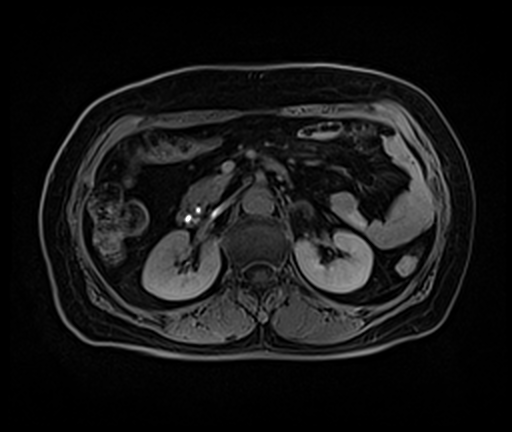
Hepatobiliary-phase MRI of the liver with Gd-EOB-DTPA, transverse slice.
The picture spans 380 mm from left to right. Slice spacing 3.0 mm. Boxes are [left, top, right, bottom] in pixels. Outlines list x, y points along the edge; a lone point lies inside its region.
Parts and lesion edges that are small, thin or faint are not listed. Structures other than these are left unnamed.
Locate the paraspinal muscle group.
The right paraspinal muscle group occupies outline 232,290 239,290 253,302 253,313 241,301 233,302 233,307 239,308 248,322 251,320 251,329 245,335 238,337 228,333 221,341 202,343 166,331 168,322 195,318. The left paraspinal muscle group occupies outline 290,286 318,312 328,316 357,316 361,320 359,329 333,341 304,341 280,333 272,323 276,308 266,311 264,302 272,294 283,294 283,305 289,306.